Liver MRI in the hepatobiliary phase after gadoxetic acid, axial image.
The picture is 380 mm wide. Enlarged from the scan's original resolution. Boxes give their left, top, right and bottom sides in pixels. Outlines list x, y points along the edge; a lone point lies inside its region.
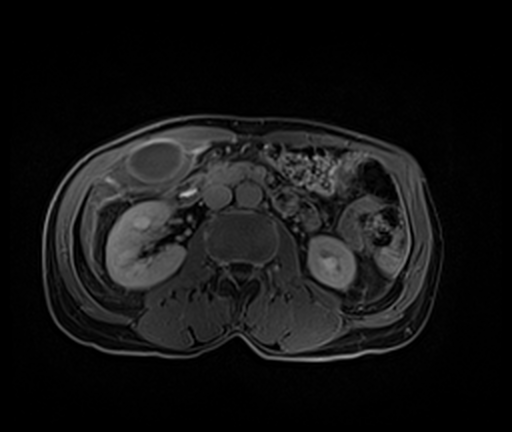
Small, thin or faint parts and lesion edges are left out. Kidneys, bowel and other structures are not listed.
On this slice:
- Right paraspinal musculature: left=138, top=292, right=233, bottom=349
- Left paraspinal musculature: left=246, top=290, right=341, bottom=351